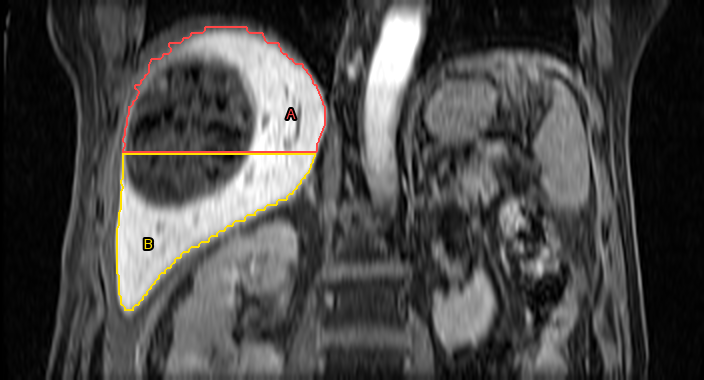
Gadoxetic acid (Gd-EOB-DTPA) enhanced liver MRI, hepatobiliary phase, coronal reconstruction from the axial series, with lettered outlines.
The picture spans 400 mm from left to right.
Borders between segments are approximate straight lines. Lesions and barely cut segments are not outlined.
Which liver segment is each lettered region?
A: segment VII (right posterior section, superior)
B: segment VI (right posterior section, inferior)